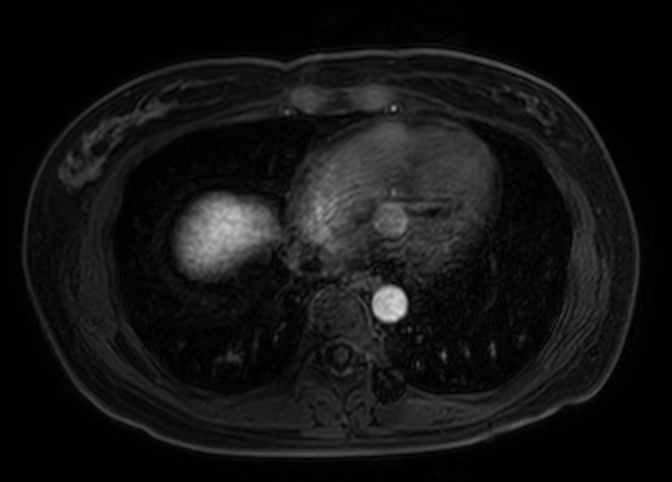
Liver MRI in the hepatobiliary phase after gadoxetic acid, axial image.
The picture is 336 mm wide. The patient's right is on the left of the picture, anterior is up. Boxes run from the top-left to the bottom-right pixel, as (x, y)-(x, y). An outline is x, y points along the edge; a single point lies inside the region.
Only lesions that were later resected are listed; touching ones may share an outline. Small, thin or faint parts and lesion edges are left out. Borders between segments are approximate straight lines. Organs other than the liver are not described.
On this slice:
- Segment IV (left medial section): outline (218, 196) (247, 202) (261, 210) (265, 216) (265, 231) (261, 235) (248, 233) (200, 209) (202, 202)
- Segment VIII (right anterior section, superior): outline (196, 210) (257, 236) (257, 243) (225, 267) (205, 273) (190, 271) (180, 255) (180, 232)